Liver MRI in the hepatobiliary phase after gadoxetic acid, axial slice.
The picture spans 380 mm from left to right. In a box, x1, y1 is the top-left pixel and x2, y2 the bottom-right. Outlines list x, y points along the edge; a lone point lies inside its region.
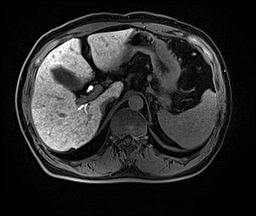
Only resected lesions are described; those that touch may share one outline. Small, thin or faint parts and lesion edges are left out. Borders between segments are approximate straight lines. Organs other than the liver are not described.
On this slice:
- Segment I: outline 118,81 122,83 122,89 120,91 119,95 117,97 114,96 109,97 101,102 98,99 98,97 101,94 102,94 113,83
- Segment III: outline 127,29 131,29 132,30 123,43 120,63 117,67 113,69 104,70 99,68 94,62 91,47 88,42 88,37 92,34 120,31
- Segment IV: outline 71,39 78,40 80,54 91,69 91,75 87,79 81,79 72,71 61,65 57,65 51,68 50,70 42,65 45,58 51,51
- Segment V: outline 41,65 50,71 53,79 58,84 73,94 74,102 78,108 83,109 92,101 97,99 100,102 99,108 34,120 31,104 36,75
- Segment VI: outline 95,109 99,109 100,119 97,128 91,138 78,147 70,147 65,150 54,149 46,144 40,136 34,121 55,116 78,114
No lesion that was later resected is cut by this slice.